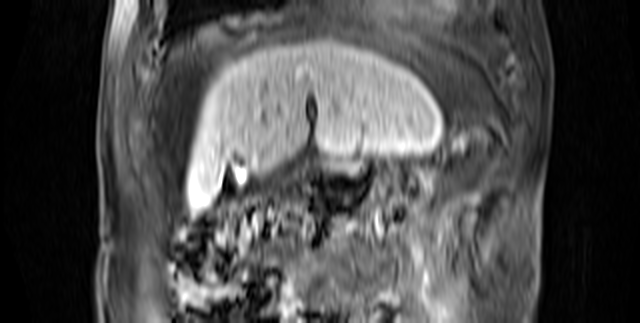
Gadoxetic acid (Gd-EOB-DTPA) enhanced liver MRI, hepatobiliary phase, coronal reconstruction from the axial series.
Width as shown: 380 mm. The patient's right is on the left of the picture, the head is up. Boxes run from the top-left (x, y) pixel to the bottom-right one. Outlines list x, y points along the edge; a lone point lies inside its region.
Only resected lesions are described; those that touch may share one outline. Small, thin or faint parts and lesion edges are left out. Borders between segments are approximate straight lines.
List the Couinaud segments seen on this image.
S2, S3, S4 and S5.
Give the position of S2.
Outline 327,40 346,40 348,45 360,45 362,50 376,50 379,56 385,56 385,59 393,61 395,66 403,66 403,69 409,71 415,79 315,80 314,77 318,74 326,54.
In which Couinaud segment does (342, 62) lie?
S2.